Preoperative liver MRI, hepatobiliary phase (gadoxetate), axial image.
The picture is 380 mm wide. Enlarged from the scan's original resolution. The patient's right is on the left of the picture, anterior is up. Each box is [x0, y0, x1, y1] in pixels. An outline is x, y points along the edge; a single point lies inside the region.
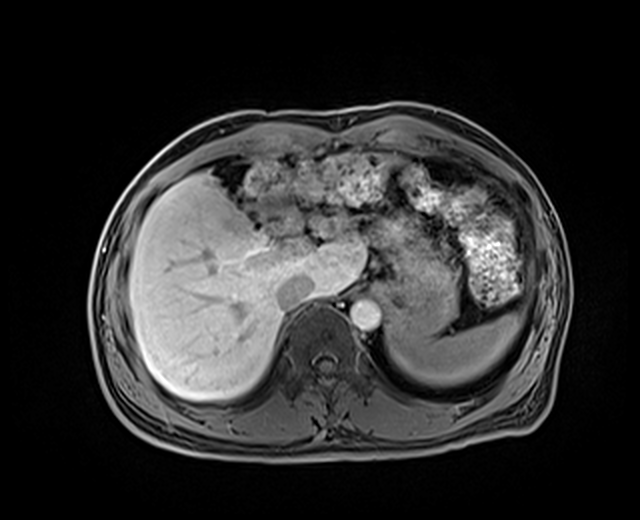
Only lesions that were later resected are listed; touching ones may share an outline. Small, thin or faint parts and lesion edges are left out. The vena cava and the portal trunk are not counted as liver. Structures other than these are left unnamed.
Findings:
- Liver: [128, 172, 367, 399]
- Spleen: outline 508,314 517,316 511,339 491,361 463,375 420,375 392,351 394,344 417,346 418,342 439,342 448,336 465,334 483,328 484,324 499,322
This slice passes through no resected lesion.